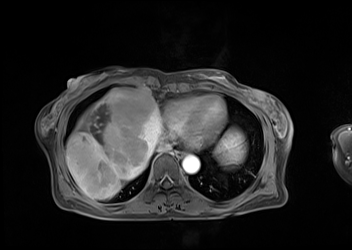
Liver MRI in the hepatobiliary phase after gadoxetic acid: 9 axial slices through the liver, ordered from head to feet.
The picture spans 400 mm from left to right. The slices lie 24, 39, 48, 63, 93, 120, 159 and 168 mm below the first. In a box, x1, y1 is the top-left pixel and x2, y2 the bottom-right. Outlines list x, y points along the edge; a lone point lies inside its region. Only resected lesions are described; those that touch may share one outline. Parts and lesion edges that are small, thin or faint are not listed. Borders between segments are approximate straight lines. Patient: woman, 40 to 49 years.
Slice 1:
Seen here: segments 7 and 8. Lesion at x1=67 y1=88 x2=157 y2=199, in segments 7 and 8, longest diameter 135 mm here.
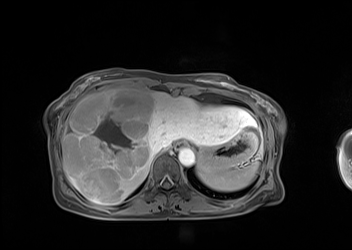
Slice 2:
Seen here: segments 2, 4, 7 and 8. Lesion at x1=63 y1=88 x2=157 y2=201, located in segments 7 and 8, longest diameter 140 mm here.
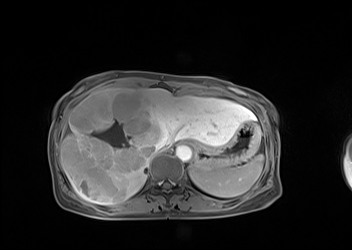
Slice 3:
Seen here: segments 2, 4, 7 and 8. Lesion at x1=61 y1=86 x2=162 y2=203, in segments 7 and 8, measuring 140 mm on this slice.
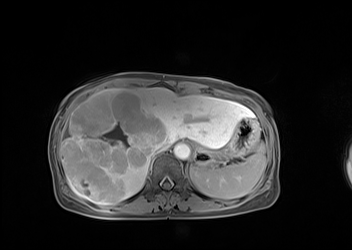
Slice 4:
Seen here: segments 2, 4, 7 and 8. Lesion at x1=60 y1=89 x2=168 y2=205, located in segments 7 and 8, longest diameter 136 mm here.
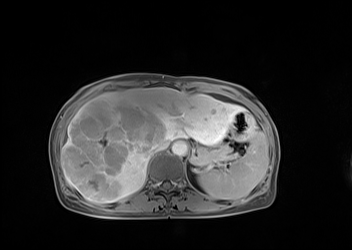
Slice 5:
Seen here: segments 1, 2, 4, 7 and 8. Lesion at x1=62 y1=96 x2=167 y2=202, in segments 7 and 8, measuring 129 mm on this slice.
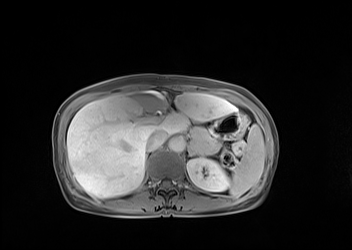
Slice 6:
Seen here: segments 1, 3, 7 and 8.
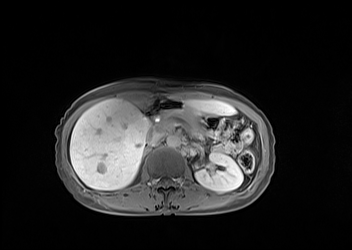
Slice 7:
Seen here: segments 3, 5 and 6.
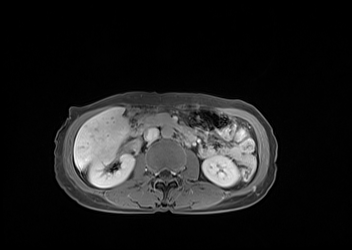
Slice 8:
Seen here: segments 5 and 6.
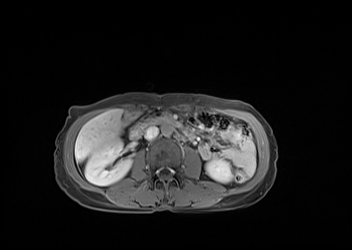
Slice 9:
Seen here: the liver.
Impression: lesion in segments 7 and 8, up to 141 mm across; later resected. Histology of the resected specimen: hepatocellular carcinoma. Non-tumoral liver on pathology: fibrosis or cirrhosis.